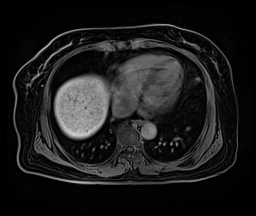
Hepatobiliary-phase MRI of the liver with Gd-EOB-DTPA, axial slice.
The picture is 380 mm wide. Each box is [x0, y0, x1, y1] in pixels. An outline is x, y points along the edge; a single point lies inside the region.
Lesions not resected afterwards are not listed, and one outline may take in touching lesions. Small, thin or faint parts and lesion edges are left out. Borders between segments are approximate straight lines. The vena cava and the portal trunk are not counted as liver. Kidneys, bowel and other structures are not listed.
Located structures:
- Liver: outline 83,76 94,76 102,81 107,93 107,107 105,117 102,123 94,132 84,137 74,137 64,131 57,120 55,114 55,98 59,89 65,83 75,78
This slice passes through no resected lesion.